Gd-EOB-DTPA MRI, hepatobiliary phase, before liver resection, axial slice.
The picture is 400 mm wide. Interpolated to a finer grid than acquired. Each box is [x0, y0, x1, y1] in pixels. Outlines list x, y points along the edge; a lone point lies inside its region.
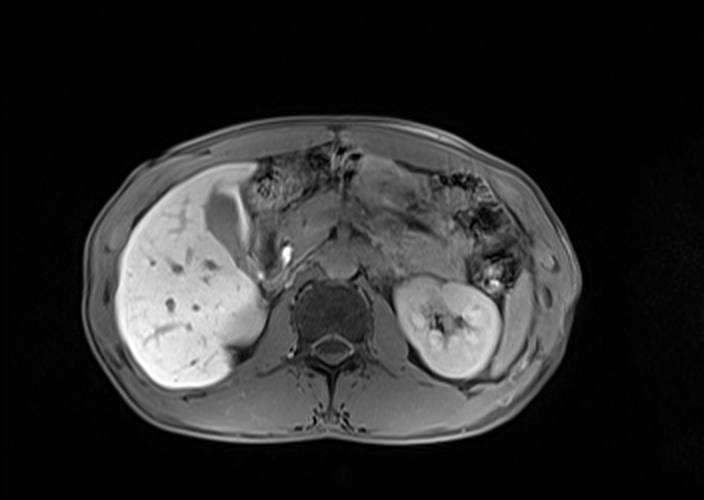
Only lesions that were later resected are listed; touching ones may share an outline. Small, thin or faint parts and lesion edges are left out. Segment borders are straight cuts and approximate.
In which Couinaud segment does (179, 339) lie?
Segment VI (right posterior section, inferior).
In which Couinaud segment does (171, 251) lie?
Segment V (right anterior section, inferior).
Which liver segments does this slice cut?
Segments IV, V and VI.